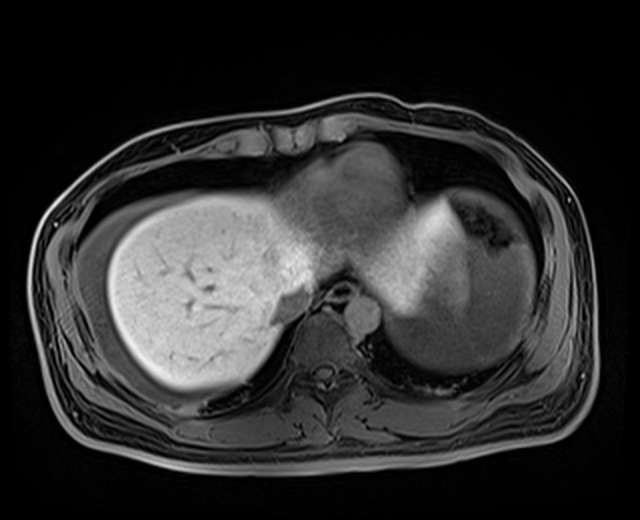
Hepatobiliary-phase MRI of the liver with Gd-EOB-DTPA, axial image.
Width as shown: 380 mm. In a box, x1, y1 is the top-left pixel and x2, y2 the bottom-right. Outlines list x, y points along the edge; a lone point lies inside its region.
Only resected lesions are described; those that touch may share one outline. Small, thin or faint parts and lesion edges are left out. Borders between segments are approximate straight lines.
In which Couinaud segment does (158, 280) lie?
Segment VIII.
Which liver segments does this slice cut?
Segments II, IV, VII and VIII.
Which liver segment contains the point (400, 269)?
Segment II.